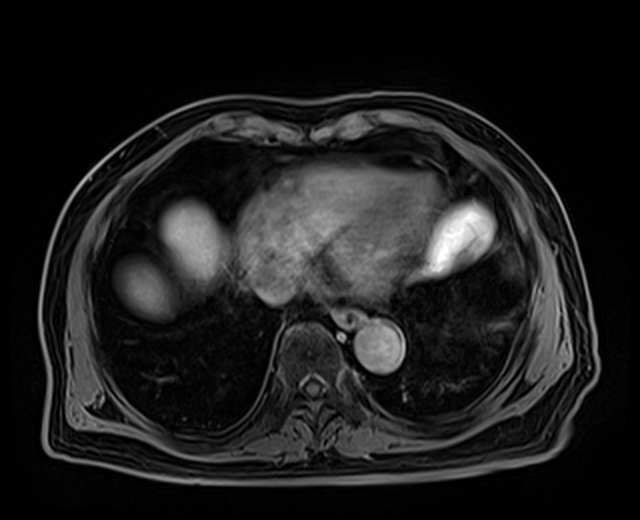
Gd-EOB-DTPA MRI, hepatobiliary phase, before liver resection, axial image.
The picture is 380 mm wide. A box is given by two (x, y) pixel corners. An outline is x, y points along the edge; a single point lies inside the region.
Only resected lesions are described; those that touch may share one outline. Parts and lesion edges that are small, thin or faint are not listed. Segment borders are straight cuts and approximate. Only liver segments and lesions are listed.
Couinaud segment II: outline (470, 198) (481, 200) (493, 212) (495, 231) (487, 247) (479, 255) (462, 255) (454, 259) (447, 271) (437, 277) (426, 275) (422, 258) (436, 224) (450, 206). Couinaud segment IV lies at outline (178, 200) (207, 206) (207, 209) (213, 212) (211, 215) (217, 224) (217, 235) (223, 245) (210, 235) (197, 219) (176, 203). Couinaud segment VIII: outline (134, 262) (149, 266) (161, 274) (161, 279) (165, 286) (165, 301) (159, 307) (146, 307) (142, 305) (128, 291) (126, 287) (126, 272) (130, 266) (134, 265) and outline (174, 204) (179, 204) (223, 246) (223, 259) (211, 277) (196, 277) (186, 271) (168, 244) (164, 243) (160, 220).
No lesion that was later resected is cut by this slice.